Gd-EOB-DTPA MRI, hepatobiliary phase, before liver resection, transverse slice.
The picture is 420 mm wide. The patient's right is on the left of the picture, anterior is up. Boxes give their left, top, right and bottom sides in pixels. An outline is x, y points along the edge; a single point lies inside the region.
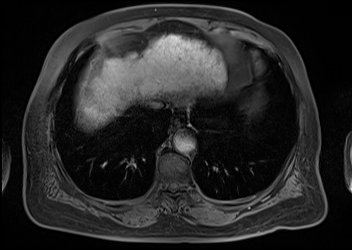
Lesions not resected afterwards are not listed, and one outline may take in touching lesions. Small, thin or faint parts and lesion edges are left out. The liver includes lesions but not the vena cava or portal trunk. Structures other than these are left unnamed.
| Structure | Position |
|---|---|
| liver | outline (169, 34) (178, 34) (186, 39) (202, 41) (207, 48) (216, 49) (226, 68) (223, 86) (204, 91) (173, 89) (168, 92) (153, 93) (148, 97) (140, 93) (132, 97) (125, 97) (117, 112) (108, 119) (103, 121) (91, 120) (85, 113) (85, 99) (88, 96) (93, 79) (101, 72) (105, 60) (137, 61) (144, 57) (145, 52) (156, 41) |
No resected lesion lies on this slice.